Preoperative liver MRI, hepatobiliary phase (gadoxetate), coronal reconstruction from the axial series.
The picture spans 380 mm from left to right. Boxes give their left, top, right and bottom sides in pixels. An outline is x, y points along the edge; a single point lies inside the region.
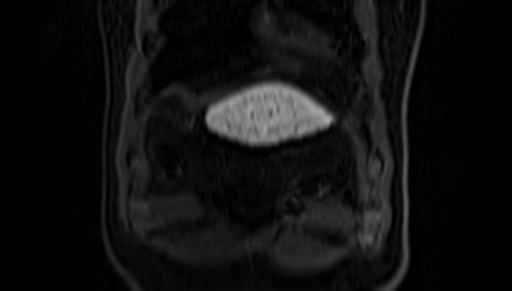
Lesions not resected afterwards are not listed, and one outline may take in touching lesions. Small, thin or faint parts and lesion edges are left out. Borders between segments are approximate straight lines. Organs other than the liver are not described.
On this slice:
- Segment II: left=236, top=85, right=303, bottom=96
- Segment III: left=206, top=97, right=331, bottom=144